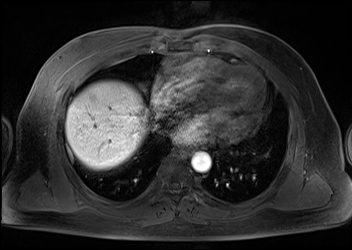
Hepatobiliary-phase MRI of the liver with Gd-EOB-DTPA, axial slice.
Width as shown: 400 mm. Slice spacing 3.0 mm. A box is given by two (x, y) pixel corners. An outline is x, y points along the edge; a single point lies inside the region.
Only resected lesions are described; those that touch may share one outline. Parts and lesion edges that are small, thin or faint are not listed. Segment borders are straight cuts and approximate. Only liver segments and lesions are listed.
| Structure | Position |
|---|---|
| segment 4 | outline (101, 83) (116, 84) (128, 89) (138, 100) (145, 113) (142, 115) (132, 111) (88, 89) (90, 87) |
| segment 7 | outline (134, 139) (139, 139) (140, 142) (122, 158) (103, 167) (97, 167) (87, 163) (76, 153) (77, 150) (86, 149) (89, 147) (102, 146) |
| segment 8 | outline (87, 89) (100, 97) (140, 115) (143, 118) (140, 137) (102, 145) (93, 145) (75, 150) (67, 133) (67, 117) (72, 102) |
No resected lesion lies on this slice.